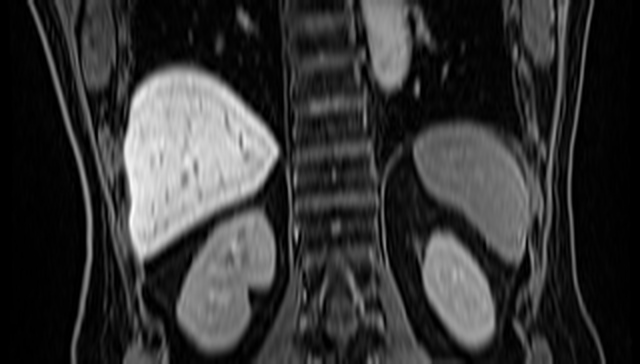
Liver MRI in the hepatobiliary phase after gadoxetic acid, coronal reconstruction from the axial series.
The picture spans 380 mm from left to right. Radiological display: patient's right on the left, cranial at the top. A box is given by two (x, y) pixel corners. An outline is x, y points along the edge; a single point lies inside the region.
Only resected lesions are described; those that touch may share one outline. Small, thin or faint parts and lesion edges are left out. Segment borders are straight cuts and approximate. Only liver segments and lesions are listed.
{"Couinaud segment VI": "(164, 204)", "Couinaud segment VII": "(181, 120)"}
This slice passes through no resected lesion.